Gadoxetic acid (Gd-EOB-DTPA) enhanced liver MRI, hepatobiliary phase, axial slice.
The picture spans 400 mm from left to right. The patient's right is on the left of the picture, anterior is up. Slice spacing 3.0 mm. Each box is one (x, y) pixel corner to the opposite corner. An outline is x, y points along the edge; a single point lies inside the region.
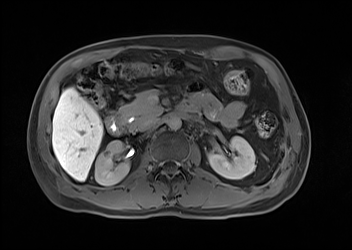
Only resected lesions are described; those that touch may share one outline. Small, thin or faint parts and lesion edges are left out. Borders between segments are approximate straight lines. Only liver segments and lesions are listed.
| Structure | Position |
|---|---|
| segment V | (73, 115) |
| segment VI | (75, 152) |